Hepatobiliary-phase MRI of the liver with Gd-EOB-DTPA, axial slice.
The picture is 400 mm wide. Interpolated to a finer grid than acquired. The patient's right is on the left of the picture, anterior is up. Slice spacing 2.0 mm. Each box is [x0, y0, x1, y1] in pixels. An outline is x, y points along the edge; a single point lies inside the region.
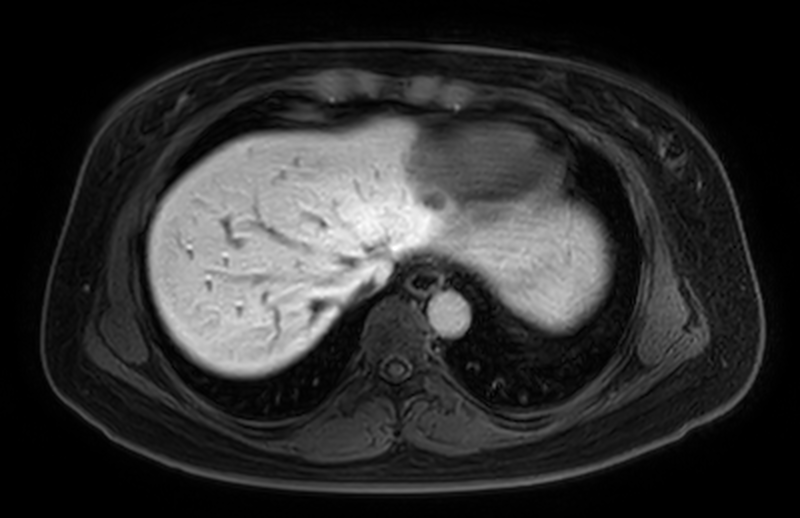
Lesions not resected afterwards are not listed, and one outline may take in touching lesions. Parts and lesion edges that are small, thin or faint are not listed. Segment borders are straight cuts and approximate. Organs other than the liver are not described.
Segment I (caudate lobe): [362, 258, 391, 287]. Segment II (left lateral section, superior) occupies outline 386,118 433,138 451,176 449,187 439,191 462,212 491,214 532,196 581,208 603,240 605,279 595,301 575,321 548,325 510,305 481,271 437,247 378,257 352,132. Segment IV (left medial section): outline 274,132 351,134 377,254 363,269 302,243 182,181 188,172 224,146. Segment VII (right posterior section, superior): [160, 300, 341, 375]. Segment VIII (right anterior section, superior) is seen at outline 180,182 361,270 363,279 343,299 158,309 150,281 150,234 164,198. The liver lesion occupies [402, 130, 451, 209], located in segment II, 41 mm across on this slice, hypointense to the surrounding liver.